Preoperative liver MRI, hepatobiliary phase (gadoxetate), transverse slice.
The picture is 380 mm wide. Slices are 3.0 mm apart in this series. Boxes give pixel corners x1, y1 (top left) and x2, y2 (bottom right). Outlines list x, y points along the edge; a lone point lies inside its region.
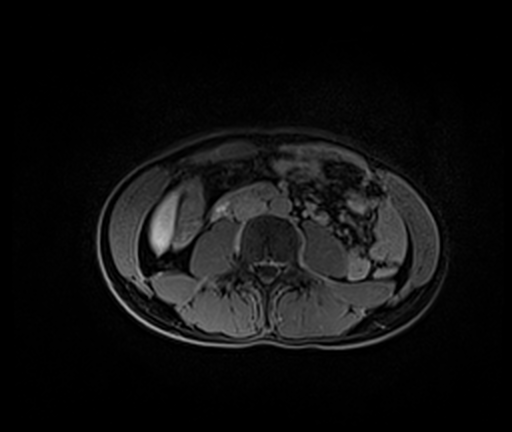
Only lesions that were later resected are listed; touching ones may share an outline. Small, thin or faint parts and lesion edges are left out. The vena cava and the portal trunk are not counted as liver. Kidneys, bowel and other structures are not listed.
The liver occupies x1=152 y1=194 x2=177 y2=251. The right paraspinal musculature lies at x1=180 y1=292 x2=253 y2=337. The left paraspinal musculature lies at x1=280 y1=288 x2=363 y2=339.
No lesion that was later resected is cut by this slice.